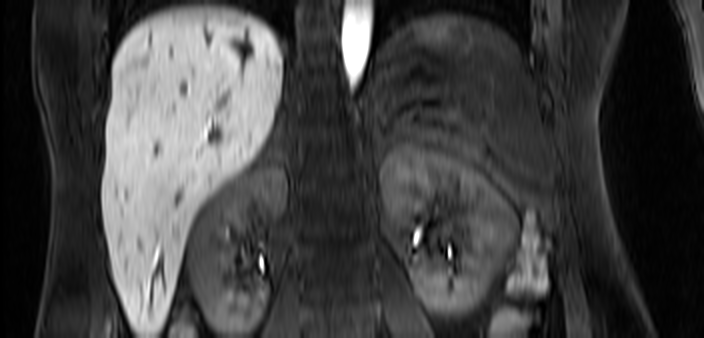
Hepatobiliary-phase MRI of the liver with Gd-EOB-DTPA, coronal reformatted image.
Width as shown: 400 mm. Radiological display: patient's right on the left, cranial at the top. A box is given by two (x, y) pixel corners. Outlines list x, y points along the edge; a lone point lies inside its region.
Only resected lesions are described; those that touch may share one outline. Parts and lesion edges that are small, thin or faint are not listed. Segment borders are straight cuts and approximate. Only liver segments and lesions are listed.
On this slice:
- Segment V: (154, 179)
- Segment VI: (227, 148)
- Segment VII: (243, 81)
- Segment VIII: (159, 74)
No resected lesion lies on this slice.